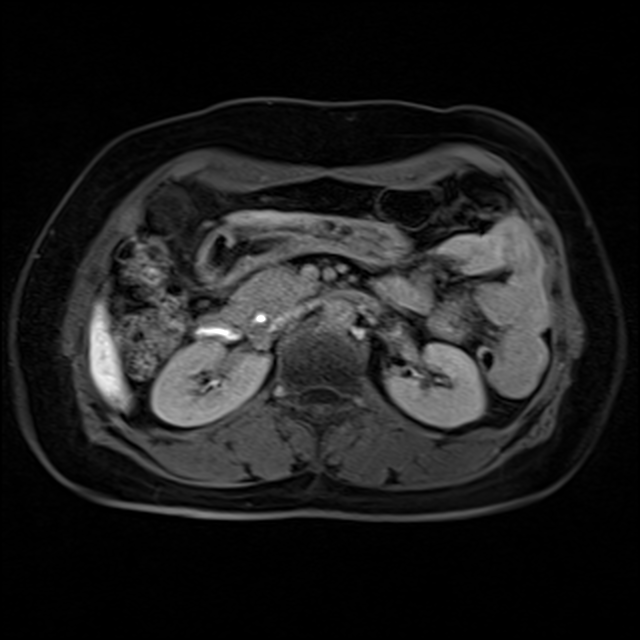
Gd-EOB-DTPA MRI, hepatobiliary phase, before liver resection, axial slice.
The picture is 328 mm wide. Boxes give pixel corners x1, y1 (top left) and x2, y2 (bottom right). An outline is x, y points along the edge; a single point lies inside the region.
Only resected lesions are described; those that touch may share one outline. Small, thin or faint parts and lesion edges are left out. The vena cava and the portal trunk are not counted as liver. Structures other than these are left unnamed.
Liver: outline 100,294 105,294 105,327 115,344 121,377 129,394 125,407 114,407 96,389 86,357 88,324 and box x1=224 y1=210 x2=321 y2=227. The right paraspinal muscle group (erector spinae) occupies x1=156 y1=416 x2=311 y2=481. The left paraspinal muscle group (erector spinae) lies at x1=320 y1=420 x2=495 y2=485.